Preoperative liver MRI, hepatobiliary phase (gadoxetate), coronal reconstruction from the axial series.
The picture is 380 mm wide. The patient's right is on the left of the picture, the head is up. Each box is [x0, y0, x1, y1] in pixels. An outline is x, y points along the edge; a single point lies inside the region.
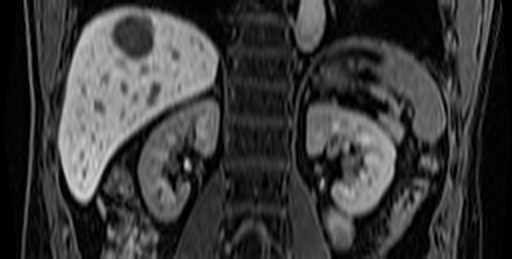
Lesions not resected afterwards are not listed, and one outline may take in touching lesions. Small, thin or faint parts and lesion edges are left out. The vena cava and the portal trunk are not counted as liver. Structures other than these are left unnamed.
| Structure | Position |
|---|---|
| liver | [60, 4, 217, 201] |
| spleen | outline 354,45 399,45 419,61 443,106 443,124 434,145 427,145 428,138 414,132 414,106 380,71 380,65 386,63 382,53 378,55 377,48 355,48 |
| liver lesion | [108, 8, 155, 64]; longest diameter 43 mm here; hypointense relative to the liver |